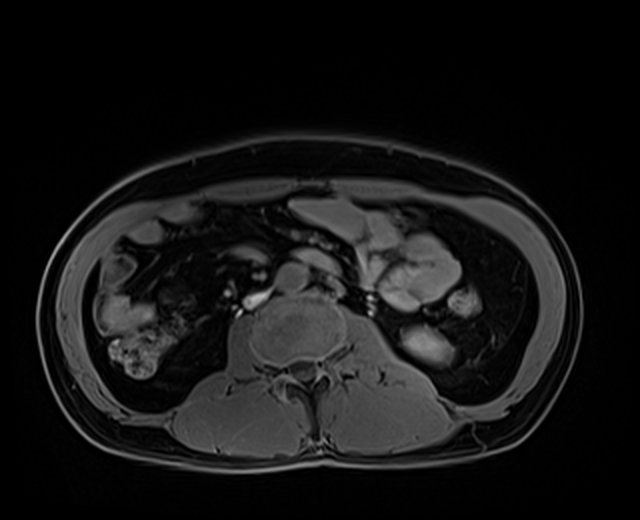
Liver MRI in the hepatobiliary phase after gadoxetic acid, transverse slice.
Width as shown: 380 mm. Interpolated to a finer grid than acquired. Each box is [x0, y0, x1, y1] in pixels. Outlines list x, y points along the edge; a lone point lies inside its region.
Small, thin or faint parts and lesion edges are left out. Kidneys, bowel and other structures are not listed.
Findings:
- Right back muscle group (paraspinal): outline 250,384 261,384 265,393 276,402 295,402 301,410 297,437 287,453 228,455 198,449 180,439 172,422 182,406 219,400 222,396 241,392
- Left back muscle group (paraspinal): outline 354,380 365,380 376,388 405,388 425,396 445,414 447,429 433,439 393,449 354,451 336,447 322,431 320,402 338,386 351,384